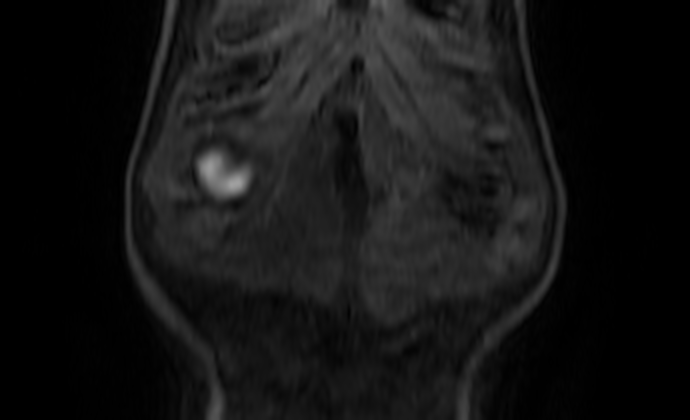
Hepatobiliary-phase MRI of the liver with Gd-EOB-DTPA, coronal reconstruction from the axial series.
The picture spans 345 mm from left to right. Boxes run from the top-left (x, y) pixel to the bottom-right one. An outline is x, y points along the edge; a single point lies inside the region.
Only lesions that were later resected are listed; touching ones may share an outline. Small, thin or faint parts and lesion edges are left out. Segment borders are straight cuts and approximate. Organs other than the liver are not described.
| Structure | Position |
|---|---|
| S4 | (212, 167) |
This slice passes through no resected lesion.